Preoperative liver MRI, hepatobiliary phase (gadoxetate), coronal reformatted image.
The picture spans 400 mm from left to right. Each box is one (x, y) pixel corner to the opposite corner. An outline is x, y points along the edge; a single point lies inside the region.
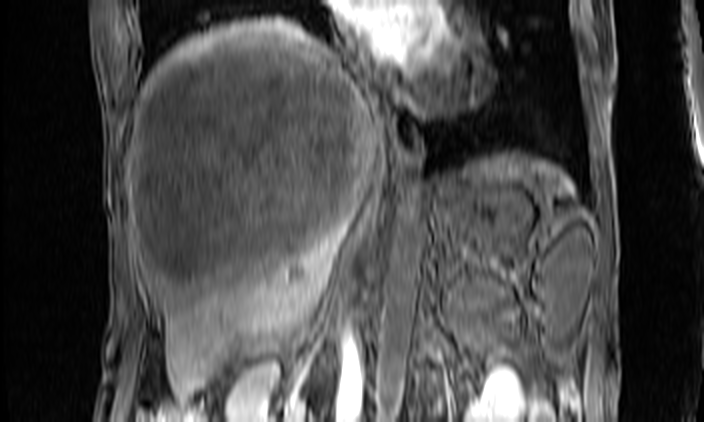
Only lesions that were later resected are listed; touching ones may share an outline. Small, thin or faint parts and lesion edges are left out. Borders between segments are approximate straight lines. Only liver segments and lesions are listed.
Segment II (left lateral section, superior) is seen at (493, 168). Segment V (right anterior section, inferior) lies at (210, 318). Segment VII (right posterior section, superior) lies at (343, 205). Segment VIII (right anterior section, superior) lies at (237, 130). Hepatic lesion: (132, 26) to (367, 305), located in segment VIII, longest diameter 174 mm here, darker than the surrounding parenchyma.